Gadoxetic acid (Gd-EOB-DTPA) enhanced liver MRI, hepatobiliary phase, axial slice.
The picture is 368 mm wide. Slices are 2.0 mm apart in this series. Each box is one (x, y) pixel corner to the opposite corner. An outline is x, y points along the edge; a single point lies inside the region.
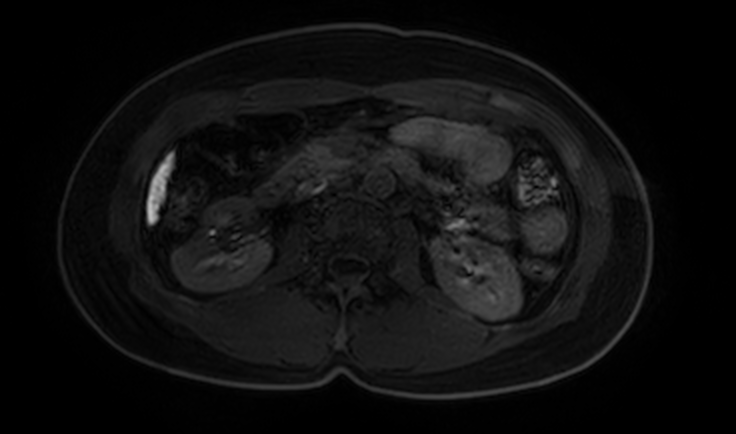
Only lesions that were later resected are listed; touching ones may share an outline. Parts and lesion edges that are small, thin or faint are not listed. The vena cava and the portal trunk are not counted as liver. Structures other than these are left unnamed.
The liver lies at outline 172,150 175,150 175,157 171,164 169,181 167,182 167,187 161,198 161,205 155,214 155,221 150,227 146,219 146,204 148,203 148,194 150,193 150,184 154,181 154,176 162,160. The right paraspinal musculature occupies (208, 290) to (333, 361). Left paraspinal musculature: (352, 300) to (489, 369).
This slice passes through no resected lesion.